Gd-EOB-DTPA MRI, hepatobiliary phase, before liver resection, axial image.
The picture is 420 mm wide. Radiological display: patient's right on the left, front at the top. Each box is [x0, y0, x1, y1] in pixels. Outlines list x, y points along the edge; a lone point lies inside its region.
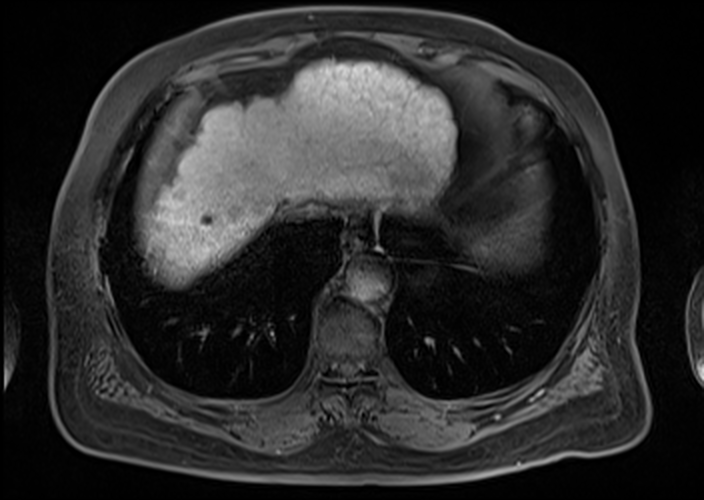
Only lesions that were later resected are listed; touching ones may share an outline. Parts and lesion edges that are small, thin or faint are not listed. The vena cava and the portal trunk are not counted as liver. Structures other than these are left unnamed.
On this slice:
- Liver: [150, 60, 455, 269]
No lesion that was later resected is cut by this slice.